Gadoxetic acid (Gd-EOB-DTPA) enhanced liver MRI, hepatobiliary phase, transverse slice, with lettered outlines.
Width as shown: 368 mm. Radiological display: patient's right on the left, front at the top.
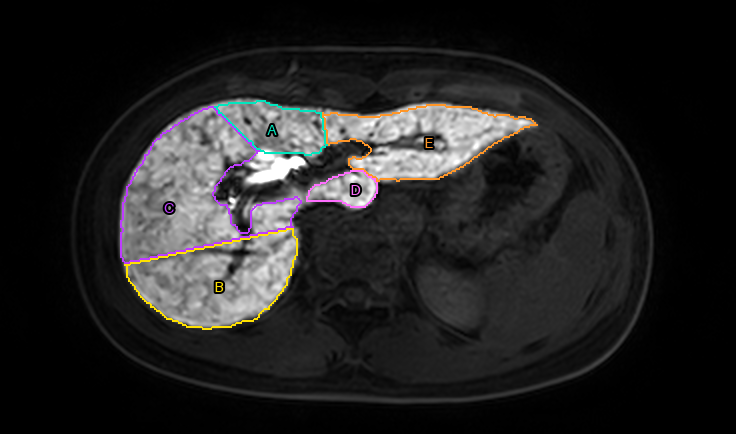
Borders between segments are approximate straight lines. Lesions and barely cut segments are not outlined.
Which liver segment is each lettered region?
A: segment IV
B: segment VI
C: segment V
D: segment I
E: segment III